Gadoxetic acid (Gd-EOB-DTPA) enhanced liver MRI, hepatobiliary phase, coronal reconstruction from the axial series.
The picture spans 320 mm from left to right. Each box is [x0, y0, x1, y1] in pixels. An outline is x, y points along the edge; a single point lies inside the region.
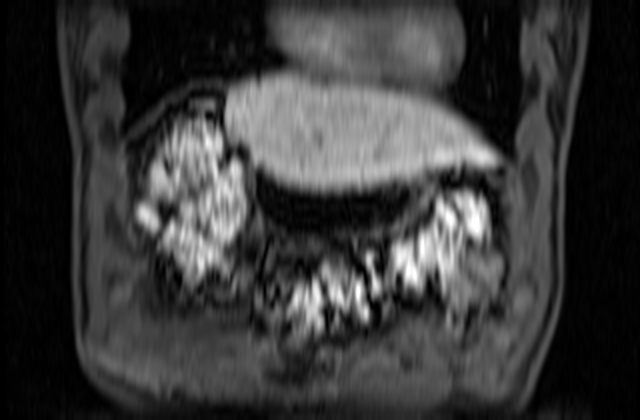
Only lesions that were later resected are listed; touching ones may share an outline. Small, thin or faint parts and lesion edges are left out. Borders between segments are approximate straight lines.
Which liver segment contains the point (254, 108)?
Segment IV.
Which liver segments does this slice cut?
Segments II, III and IV.
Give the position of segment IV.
Outline 253,77 300,77 301,89 289,106 287,117 272,132 259,132 256,139 235,139 226,124 228,92 234,91 237,84 250,84.